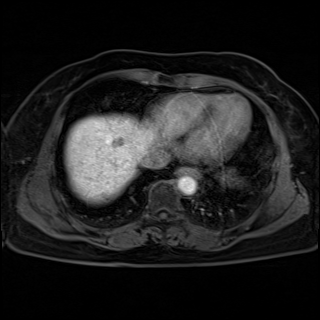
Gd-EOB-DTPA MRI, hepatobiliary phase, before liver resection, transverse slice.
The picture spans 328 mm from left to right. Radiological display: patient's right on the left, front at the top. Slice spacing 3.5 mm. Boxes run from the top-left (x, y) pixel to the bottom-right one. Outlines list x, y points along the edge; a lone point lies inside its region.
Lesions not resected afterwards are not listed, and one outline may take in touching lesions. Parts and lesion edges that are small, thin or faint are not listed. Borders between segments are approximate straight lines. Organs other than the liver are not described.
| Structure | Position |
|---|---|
| segment IV | outline 105,113 124,113 135,117 154,134 155,141 151,148 147,152 143,152 87,117 |
| segment VII | outline 134,168 137,168 138,170 125,188 115,196 102,202 89,202 85,200 73,189 69,182 69,180 73,179 |
| segment VIII | outline 82,118 89,119 137,148 141,152 142,157 136,167 68,179 64,169 64,143 70,126 |
No lesion that was later resected is cut by this slice.